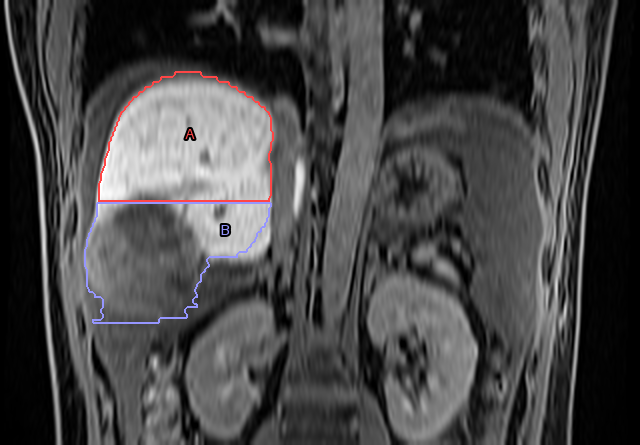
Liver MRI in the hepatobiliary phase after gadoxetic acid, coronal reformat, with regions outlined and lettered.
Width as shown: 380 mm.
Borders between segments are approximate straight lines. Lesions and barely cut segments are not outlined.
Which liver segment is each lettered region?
A: segment VIII
B: segment V